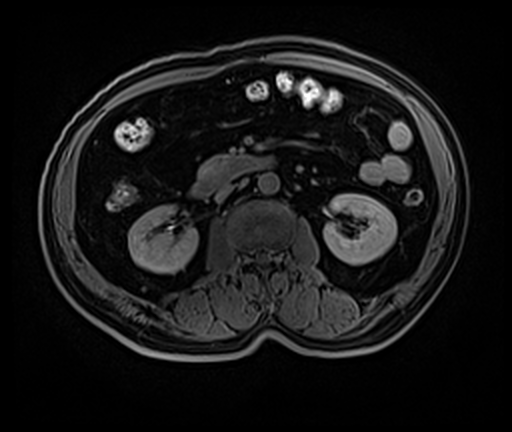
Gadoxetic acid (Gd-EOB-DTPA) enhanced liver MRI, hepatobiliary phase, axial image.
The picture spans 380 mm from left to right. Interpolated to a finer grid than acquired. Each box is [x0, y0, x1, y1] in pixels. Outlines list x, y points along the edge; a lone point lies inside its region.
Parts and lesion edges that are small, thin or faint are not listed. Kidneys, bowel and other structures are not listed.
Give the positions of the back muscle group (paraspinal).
Right back muscle group (paraspinal): [176, 274, 259, 335]. Left back muscle group (paraspinal): [272, 274, 359, 337].